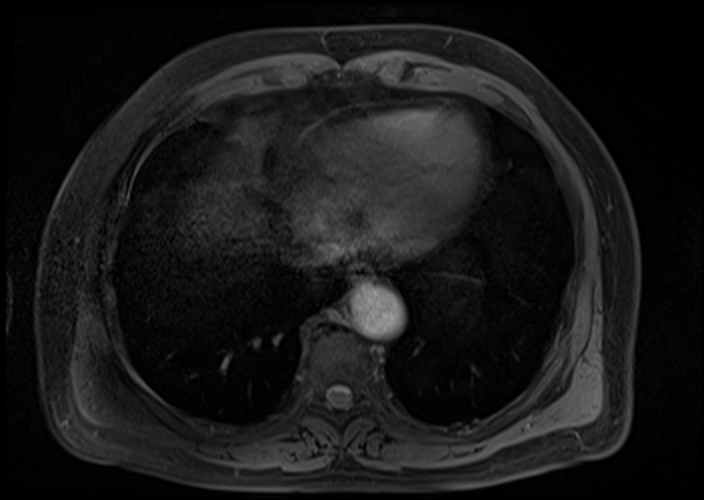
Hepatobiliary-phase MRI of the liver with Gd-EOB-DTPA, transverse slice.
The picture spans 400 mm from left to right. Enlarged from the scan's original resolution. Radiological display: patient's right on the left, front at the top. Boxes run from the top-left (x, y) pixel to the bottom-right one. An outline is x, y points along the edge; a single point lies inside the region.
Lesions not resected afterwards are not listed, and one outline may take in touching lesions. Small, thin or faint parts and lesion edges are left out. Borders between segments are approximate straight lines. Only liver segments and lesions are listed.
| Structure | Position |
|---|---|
| segment IV | outline 214,186 231,186 232,188 239,188 240,190 245,190 246,192 253,194 253,197 263,206 263,209 267,214 267,225 262,229 253,219 250,219 237,205 234,205 221,191 218,191 |
| segment VIII | outline 188,182 211,184 261,229 252,229 223,243 202,243 186,237 180,227 180,196 |